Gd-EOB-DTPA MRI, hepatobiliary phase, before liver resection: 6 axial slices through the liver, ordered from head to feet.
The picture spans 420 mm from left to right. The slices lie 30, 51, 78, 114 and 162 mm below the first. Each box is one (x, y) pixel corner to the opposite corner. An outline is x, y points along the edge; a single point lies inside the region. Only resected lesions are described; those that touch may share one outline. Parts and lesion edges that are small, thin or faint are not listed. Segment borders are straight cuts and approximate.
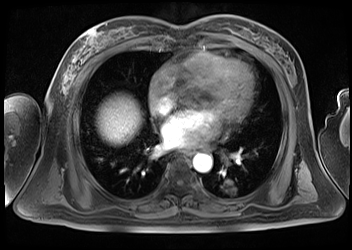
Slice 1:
Shows Couinaud segment VIII.
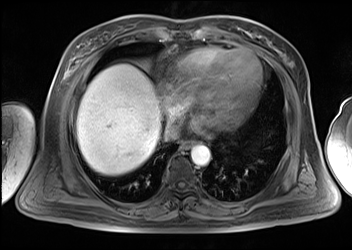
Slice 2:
Shows Couinaud segments IV, VII and VIII.
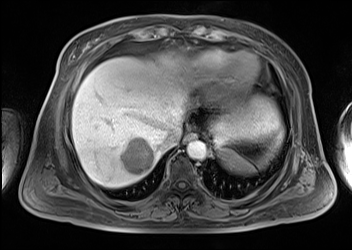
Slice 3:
Shows Couinaud segments II, IV, VII and VIII. Lesion at (120, 136) to (155, 175), in Couinaud segment VII, partly also Couinaud segment VIII, longest diameter 48 mm here, hypointense relative to the liver.
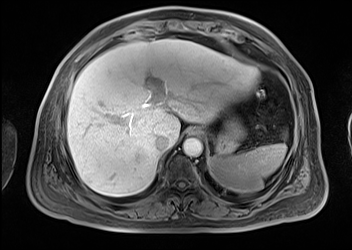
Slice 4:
Shows Couinaud segments I, II, IV, VII and VIII.
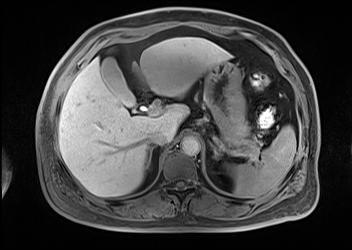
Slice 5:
Shows Couinaud segments I, III, V and VI.
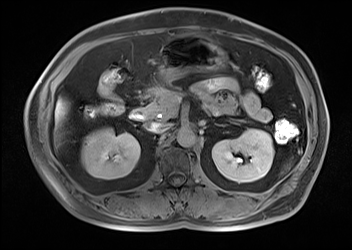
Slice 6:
Shows the liver.
Impression: lesion in Couinaud segment VII, extending into Couinaud segment VIII, up to 48 mm across; later resected.